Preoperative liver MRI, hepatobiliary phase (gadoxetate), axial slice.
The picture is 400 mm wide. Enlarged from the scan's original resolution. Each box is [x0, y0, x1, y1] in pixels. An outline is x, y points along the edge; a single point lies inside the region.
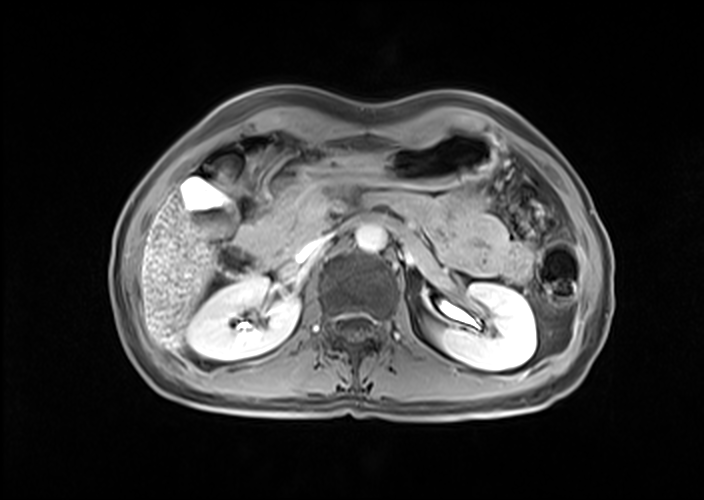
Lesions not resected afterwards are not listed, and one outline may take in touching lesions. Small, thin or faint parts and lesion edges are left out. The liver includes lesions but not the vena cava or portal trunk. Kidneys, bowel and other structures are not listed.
On this slice:
- Liver: outline 166,202 187,220 203,247 209,248 211,256 203,293 185,316 179,345 160,345 146,327 142,283 144,250 152,222
- Right back muscle group (paraspinal): outline 302,352 313,352 318,358 337,360 347,366 351,389 342,391 344,386 336,383 333,395 260,395 224,387 216,383 214,377 220,372 257,370 272,362 295,358
- Left back muscle group (paraspinal): outline 394,358 431,362 454,372 495,380 497,387 487,393 465,397 372,397 372,390 364,389 358,381 364,360
This slice passes through no resected lesion.